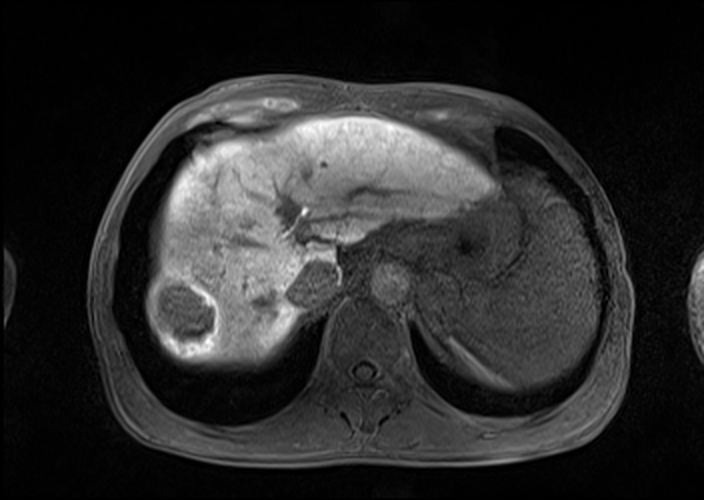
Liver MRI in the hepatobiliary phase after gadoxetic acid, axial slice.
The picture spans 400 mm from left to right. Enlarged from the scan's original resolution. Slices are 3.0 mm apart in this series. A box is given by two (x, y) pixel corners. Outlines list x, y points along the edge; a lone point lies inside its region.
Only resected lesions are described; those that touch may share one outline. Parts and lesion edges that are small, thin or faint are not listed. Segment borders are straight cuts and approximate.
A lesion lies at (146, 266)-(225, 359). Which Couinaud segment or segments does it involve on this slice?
Segments VII and VIII.
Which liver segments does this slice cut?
Segments I, II, IV, VII and VIII.
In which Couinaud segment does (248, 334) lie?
Segment VII (right posterior section, superior).
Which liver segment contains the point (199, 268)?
Segment VIII (right anterior section, superior).
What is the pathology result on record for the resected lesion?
Hepatocellular carcinoma.